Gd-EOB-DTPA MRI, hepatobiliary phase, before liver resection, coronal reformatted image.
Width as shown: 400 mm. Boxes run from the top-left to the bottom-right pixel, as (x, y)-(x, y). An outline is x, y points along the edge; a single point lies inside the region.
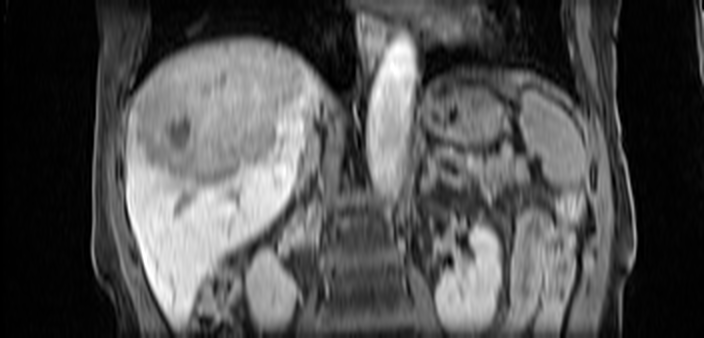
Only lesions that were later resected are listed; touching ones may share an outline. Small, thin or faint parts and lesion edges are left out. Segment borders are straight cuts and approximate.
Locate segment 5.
(126, 153)-(291, 326).
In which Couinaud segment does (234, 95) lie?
Segment 8.
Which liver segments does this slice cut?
Segments 5, 7 and 8.
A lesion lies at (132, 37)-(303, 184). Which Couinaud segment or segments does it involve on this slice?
Segment 8 with extension into segment 5.
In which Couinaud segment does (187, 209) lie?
Segment 5.
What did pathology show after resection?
Hepatocellular carcinoma.